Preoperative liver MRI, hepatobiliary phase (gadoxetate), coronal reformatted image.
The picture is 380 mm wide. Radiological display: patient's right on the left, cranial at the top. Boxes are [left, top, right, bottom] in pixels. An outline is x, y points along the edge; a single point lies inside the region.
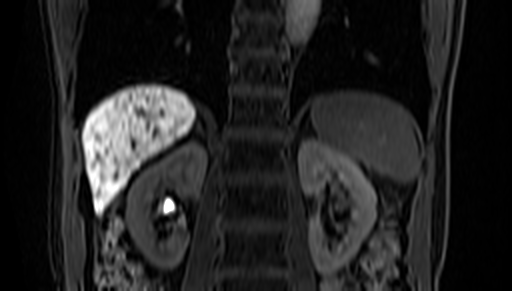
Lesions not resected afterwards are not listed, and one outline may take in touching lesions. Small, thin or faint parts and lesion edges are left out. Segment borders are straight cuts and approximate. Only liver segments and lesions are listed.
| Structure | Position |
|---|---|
| segment 6 | outline 85,129 186,129 187,132 177,136 164,149 158,149 156,153 140,161 137,168 131,170 125,184 98,213 94,208 94,195 86,168 82,140 |
| segment 7 | outline 137,85 160,85 163,89 176,89 182,93 195,110 189,128 86,128 92,110 101,101 112,97 121,89 134,89 |
This slice passes through no resected lesion.